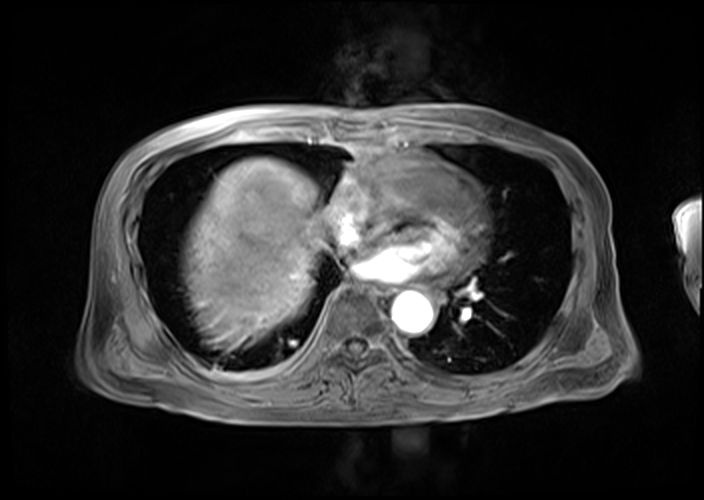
Preoperative liver MRI, hepatobiliary phase (gadoxetate), transverse slice.
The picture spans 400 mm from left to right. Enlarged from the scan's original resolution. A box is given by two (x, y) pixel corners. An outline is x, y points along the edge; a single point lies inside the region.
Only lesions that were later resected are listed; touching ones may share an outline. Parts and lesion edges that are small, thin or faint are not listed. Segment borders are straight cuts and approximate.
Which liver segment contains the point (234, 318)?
Segment VII.
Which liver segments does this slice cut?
Segments VII and VIII.
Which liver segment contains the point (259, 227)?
Segment VIII.